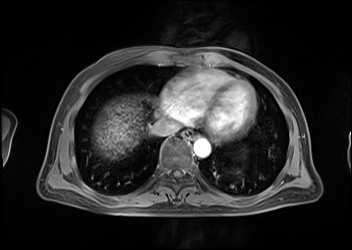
Liver MRI in the hepatobiliary phase after gadoxetic acid: 6 axial images, cranial to caudal.
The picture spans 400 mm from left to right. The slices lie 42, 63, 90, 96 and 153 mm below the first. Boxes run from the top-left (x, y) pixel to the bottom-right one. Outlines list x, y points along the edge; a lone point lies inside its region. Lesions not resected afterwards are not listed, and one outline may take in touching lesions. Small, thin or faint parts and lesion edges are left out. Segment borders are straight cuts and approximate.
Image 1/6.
Seen here: segments IV and VIII.
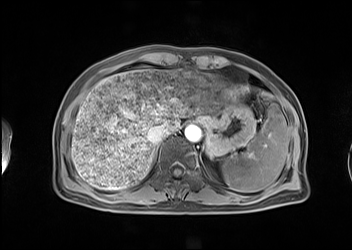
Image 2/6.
Seen here: segments I, II, IV, VII and VIII.
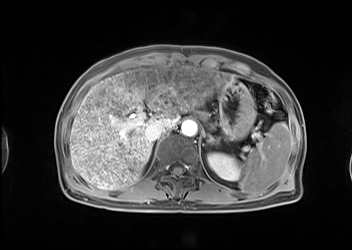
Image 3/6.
Seen here: segments I, III, IV, V and VI.
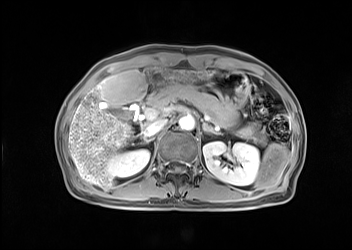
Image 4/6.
Seen here: segments III, IV, V and VI. Focal liver lesion at (101, 69) to (146, 104), located in segment IV, measuring 55 mm on this slice.
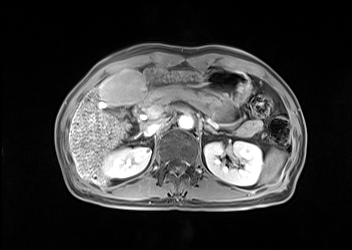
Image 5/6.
Seen here: segments III, IV, V and VI. Focal liver lesion at (99, 69) to (145, 105), lying in segment IV, 55 mm across on this slice.
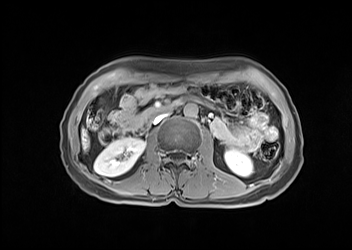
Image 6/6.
Seen here: the liver.
Overall: focal liver lesion in segment IV, up to 59 mm across; later resected. Histology of the resected specimen: hepatocellular carcinoma. Non-tumoral liver on pathology: fibrosis or cirrhosis.